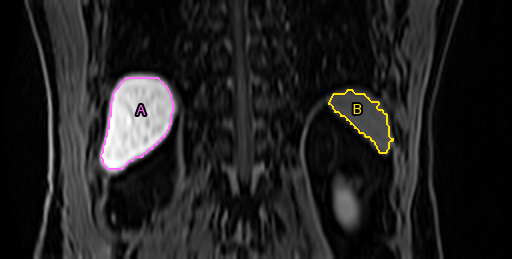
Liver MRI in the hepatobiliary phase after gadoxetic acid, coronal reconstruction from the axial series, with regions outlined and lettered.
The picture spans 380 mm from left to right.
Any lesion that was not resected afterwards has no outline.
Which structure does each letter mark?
A: liver
B: spleen